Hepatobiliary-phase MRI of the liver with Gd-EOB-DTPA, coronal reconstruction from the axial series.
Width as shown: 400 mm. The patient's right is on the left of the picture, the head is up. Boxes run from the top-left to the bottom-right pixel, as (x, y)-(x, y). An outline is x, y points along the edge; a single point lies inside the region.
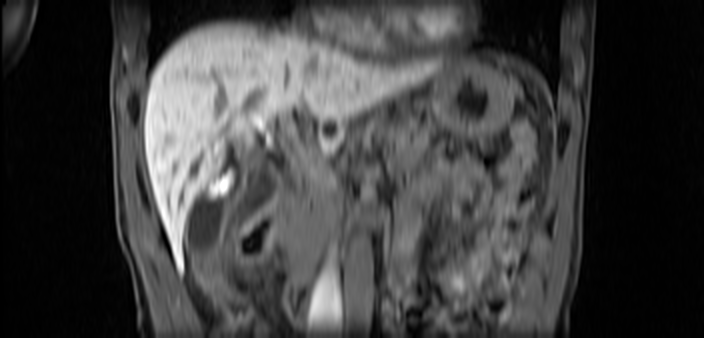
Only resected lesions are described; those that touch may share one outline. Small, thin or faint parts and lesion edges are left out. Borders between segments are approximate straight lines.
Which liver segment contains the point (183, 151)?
Segment V.
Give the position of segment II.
Outline (320, 48) (325, 48) (327, 53) (342, 53) (357, 63) (374, 63) (377, 69) (428, 69) (429, 72) (423, 83) (413, 83) (404, 94) (389, 94) (382, 105) (369, 105) (366, 110) (311, 110) (308, 101) (314, 93).
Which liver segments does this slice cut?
Segments I, II, III, IV, V and VIII.
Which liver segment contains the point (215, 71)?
Segment VIII.
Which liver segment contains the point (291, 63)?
Segment IV.